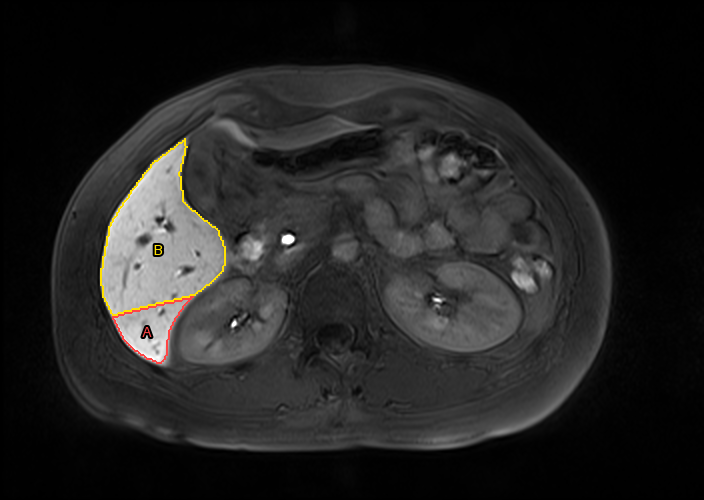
Liver MRI in the hepatobiliary phase after gadoxetic acid, axial image, with regions outlined and lettered.
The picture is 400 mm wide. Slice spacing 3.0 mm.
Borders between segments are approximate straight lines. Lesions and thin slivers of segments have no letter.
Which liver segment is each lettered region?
A: segment VI
B: segment V